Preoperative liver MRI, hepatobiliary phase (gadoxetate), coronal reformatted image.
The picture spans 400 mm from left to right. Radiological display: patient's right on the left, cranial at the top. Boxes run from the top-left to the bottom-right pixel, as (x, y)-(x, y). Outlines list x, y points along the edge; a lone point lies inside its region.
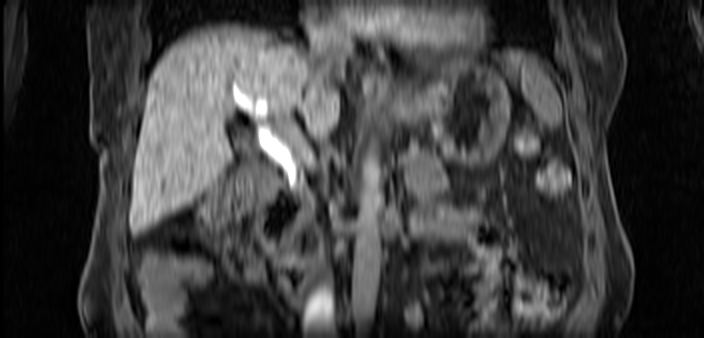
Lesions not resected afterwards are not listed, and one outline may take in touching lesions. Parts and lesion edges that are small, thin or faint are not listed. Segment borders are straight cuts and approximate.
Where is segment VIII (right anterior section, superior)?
Outline (199, 26) (254, 26) (257, 32) (268, 32) (281, 42) (290, 42) (291, 51) (305, 64) (297, 70) (297, 88) (307, 90) (307, 98) (299, 99) (290, 115) (144, 115) (146, 91) (154, 70) (175, 42) (190, 37).
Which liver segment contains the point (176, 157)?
Segment V (right anterior section, inferior).
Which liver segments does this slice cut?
Segments I, V and VIII.
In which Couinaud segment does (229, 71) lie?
Segment VIII (right anterior section, superior).